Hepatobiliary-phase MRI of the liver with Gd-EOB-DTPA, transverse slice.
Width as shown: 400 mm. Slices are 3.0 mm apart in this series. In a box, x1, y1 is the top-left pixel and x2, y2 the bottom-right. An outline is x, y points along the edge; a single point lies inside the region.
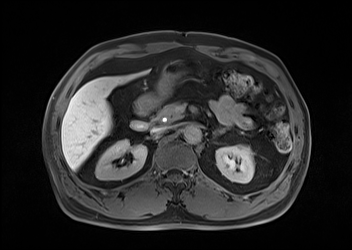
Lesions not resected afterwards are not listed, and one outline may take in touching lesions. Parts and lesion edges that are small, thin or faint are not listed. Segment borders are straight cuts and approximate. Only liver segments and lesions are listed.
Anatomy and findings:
- S4: (110, 82)
- S5: (88, 113)
- S6: (76, 148)
No resected lesion lies on this slice.